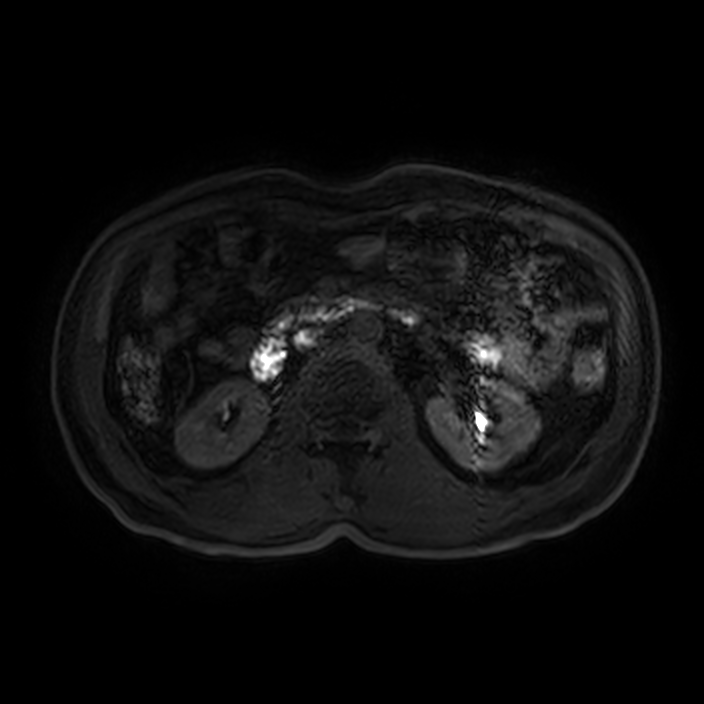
Preoperative liver MRI, hepatobiliary phase (gadoxetate), transverse slice.
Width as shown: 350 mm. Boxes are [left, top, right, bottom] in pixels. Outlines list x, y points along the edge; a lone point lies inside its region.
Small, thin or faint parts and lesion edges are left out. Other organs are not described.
Anatomy and findings:
- Right back muscle group (paraspinal): [192, 454, 341, 535]
- Left back muscle group (paraspinal): [358, 454, 507, 537]